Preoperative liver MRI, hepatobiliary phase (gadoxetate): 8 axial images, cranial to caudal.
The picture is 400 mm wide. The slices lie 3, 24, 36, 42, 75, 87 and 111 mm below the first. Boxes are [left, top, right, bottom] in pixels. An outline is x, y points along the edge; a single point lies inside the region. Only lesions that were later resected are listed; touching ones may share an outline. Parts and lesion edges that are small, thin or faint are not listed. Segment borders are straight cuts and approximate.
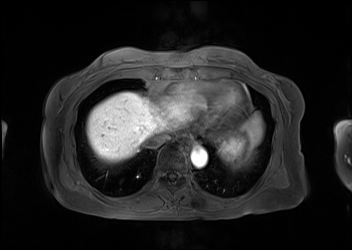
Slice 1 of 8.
Cuts segments II, IV, VII and VIII.
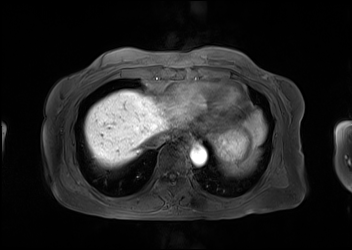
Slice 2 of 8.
Cuts segments II, IV, VII and VIII.
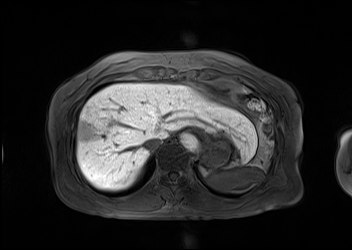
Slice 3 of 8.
Cuts segments I, II, IV, VII and VIII.
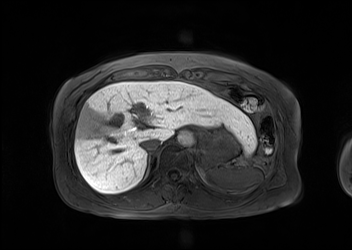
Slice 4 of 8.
Cuts segments I, II, IV, VII and VIII. Liver lesion at [105, 112, 124, 128], located in segment VIII with extension into segment IV, longest diameter 26 mm here, darker than the surrounding parenchyma.
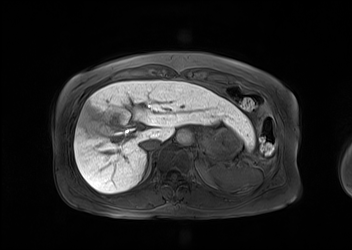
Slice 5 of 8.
Cuts segments I, III, IV, VII and VIII. Liver lesion at [109, 112, 122, 126], in segments IV and VIII, measuring 19 mm on this slice, hypointense to the surrounding liver.
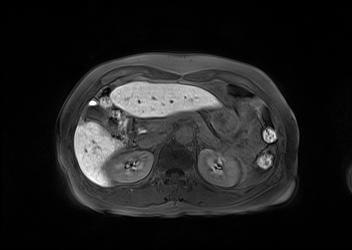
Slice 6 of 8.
Cuts segments III, V and VI.
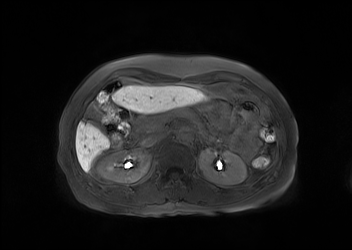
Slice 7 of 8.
Cuts segments III, V and VI.
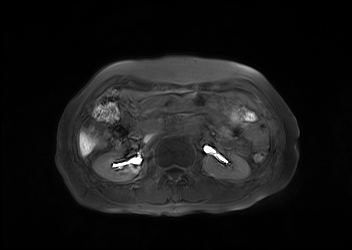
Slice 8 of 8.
Cuts the liver.
Summary: liver lesion in segments IV and VIII, up to 26 mm across; later resected. Histology of the resected specimen: hepatocellular carcinoma with intrahepatic cholangiocarcinoma. Pathology of the surrounding liver: fibrosis or cirrhosis.